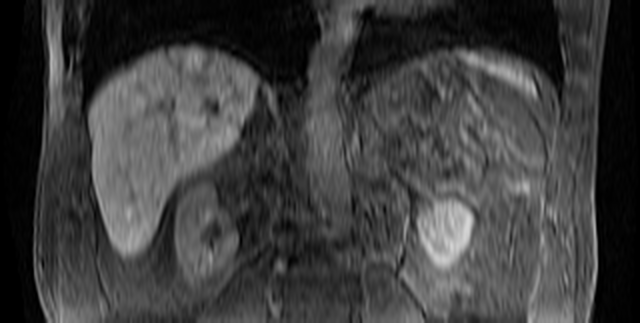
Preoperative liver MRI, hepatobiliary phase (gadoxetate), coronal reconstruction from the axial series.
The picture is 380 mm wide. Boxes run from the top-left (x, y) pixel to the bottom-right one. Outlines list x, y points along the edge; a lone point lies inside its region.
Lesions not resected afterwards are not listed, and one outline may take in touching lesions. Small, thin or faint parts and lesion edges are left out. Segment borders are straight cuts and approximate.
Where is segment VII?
Outline 173,40 196,40 198,45 212,45 221,56 241,61 249,71 253,71 257,82 251,104 94,105 98,92 116,71 126,71 149,50 165,50.
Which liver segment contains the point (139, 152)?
Segment VI.
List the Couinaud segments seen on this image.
Segments II, VI and VII.
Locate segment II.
Outline 443,50 492,50 495,56 519,56 519,66 531,66 527,71 529,80 505,80 502,75 493,75 491,70 487,70 485,65 479,65 477,60 461,60 459,55 443,55.
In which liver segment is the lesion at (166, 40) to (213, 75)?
Segment VII.
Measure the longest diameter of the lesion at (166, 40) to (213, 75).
About 29 mm.